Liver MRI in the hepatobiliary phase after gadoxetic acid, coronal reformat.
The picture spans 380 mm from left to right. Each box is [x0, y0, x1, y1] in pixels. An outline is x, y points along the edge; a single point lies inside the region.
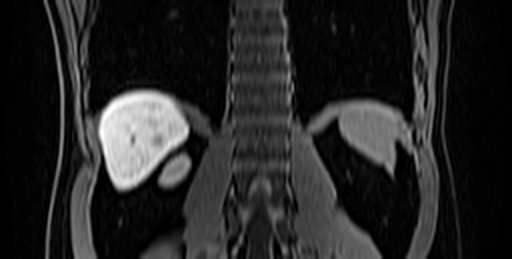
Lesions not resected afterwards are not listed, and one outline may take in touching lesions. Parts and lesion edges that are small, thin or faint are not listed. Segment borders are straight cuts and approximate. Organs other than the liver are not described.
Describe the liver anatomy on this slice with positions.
S6 is seen at outline 103,113 180,113 187,126 187,136 178,145 168,149 140,181 120,189 108,172 104,146 100,140. S7: outline 125,93 162,93 165,97 171,98 177,112 104,112 111,101.
No resected lesion lies on this slice.